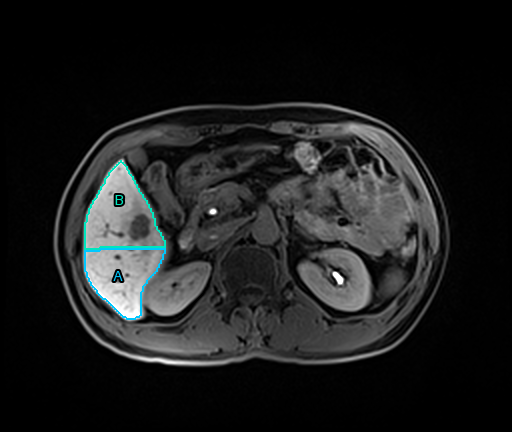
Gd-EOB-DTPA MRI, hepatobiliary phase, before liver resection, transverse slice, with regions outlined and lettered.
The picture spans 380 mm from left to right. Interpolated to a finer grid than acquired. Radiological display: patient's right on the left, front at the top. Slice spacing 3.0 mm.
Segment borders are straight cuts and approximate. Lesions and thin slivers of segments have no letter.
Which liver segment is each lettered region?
A: segment 6
B: segment 5